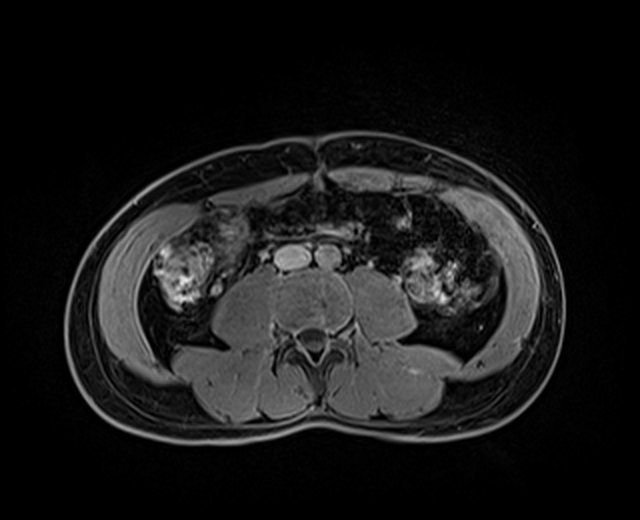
Gd-EOB-DTPA MRI, hepatobiliary phase, before liver resection, axial slice.
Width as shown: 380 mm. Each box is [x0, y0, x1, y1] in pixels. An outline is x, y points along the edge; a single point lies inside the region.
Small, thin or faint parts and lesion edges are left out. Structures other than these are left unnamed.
Anatomy and findings:
- Right paraspinal muscle group: outline 254,358 269,360 270,370 278,364 303,370 315,399 285,415 272,417 262,411 255,419 235,423 229,417 214,415 196,399 196,386 220,366
- Left paraspinal muscle group: outline 360,356 389,360 392,364 441,380 437,401 429,409 415,413 394,413 381,407 375,413 338,411 332,405 332,370 342,362 357,364